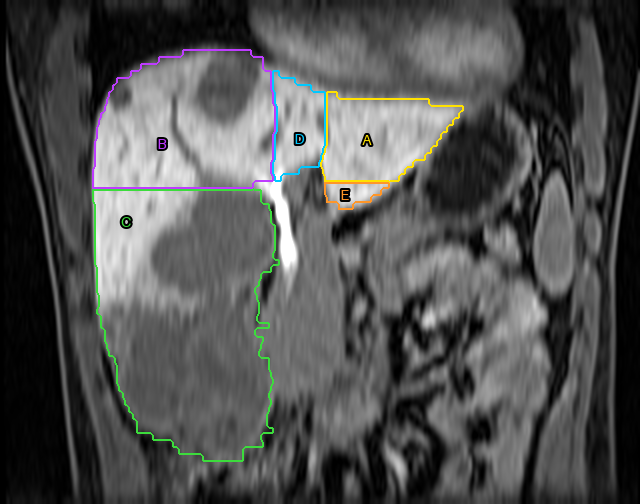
Gd-EOB-DTPA MRI, hepatobiliary phase, before liver resection, coronal reformat, with regions outlined and lettered.
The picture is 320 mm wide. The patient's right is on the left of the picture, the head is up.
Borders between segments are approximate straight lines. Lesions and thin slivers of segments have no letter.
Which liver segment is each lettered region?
A: Couinaud segment II
B: Couinaud segment VIII
C: Couinaud segment V
D: Couinaud segment IV
E: Couinaud segment III